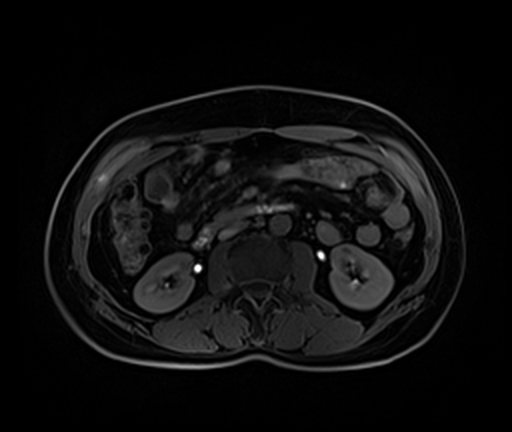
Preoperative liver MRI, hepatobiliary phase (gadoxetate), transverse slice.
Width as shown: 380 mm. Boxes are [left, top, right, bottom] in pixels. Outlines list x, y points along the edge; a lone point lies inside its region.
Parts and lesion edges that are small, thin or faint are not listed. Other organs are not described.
{"right paraspinal musculature": "outline 208,308 212,312 226,308 241,312 249,322 247,329 251,332 245,345 226,349 214,337 217,349 190,351 170,347 152,337 152,328 160,320 181,320", "left paraspinal musculature": "outline 306,306 315,306 323,310 324,314 361,322 361,337 353,343 329,351 304,351 310,343 309,339 297,347 282,347 272,337 274,318 277,318 282,310 303,312"}